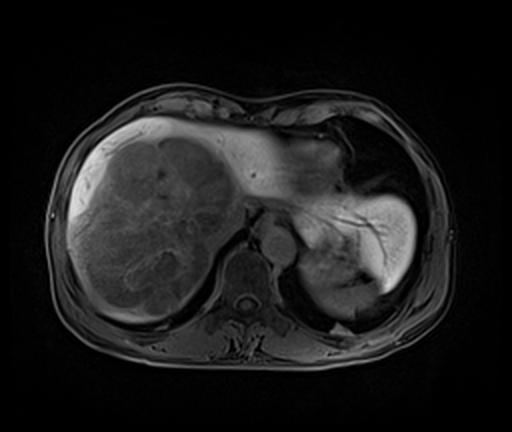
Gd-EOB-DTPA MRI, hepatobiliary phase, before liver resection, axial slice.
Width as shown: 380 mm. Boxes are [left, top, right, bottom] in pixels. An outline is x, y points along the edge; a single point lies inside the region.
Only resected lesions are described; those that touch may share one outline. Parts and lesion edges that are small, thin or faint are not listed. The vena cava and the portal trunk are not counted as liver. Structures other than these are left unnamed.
Liver: outline 148,116 251,130 277,140 281,181 304,198 405,200 415,212 415,257 409,269 378,293 378,278 358,261 355,235 328,235 308,247 294,227 291,201 246,193 209,238 207,273 179,307 153,317 120,317 98,307 68,247 70,190 98,142. Spleen: [316, 286, 375, 315]. The lesion lies at [84, 136, 237, 315], longest diameter 147 mm here, hypointense to the surrounding liver.